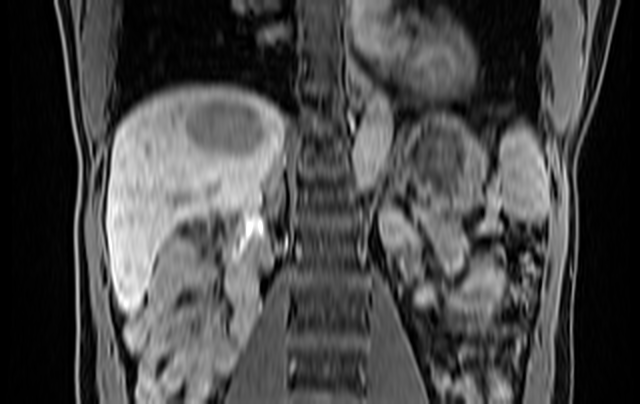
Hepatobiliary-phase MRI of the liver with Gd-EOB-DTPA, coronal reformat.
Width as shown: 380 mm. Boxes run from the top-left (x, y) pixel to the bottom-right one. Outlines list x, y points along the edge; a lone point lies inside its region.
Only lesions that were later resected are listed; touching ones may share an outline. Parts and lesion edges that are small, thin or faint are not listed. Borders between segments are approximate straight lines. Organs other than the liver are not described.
Anatomy and findings:
- Segment VI (right posterior section, inferior): outline 110,172 267,175 257,198 260,206 209,211 194,221 179,223 165,246 157,248 159,256 143,294 145,301 132,317 127,317 114,291 108,233 104,230
- Segment VII (right posterior section, superior): (110, 86) to (285, 171)
- Focal liver lesion: (186, 96) to (265, 161); located in segment VII; measuring 48 mm on this slice; hypointense relative to the liver